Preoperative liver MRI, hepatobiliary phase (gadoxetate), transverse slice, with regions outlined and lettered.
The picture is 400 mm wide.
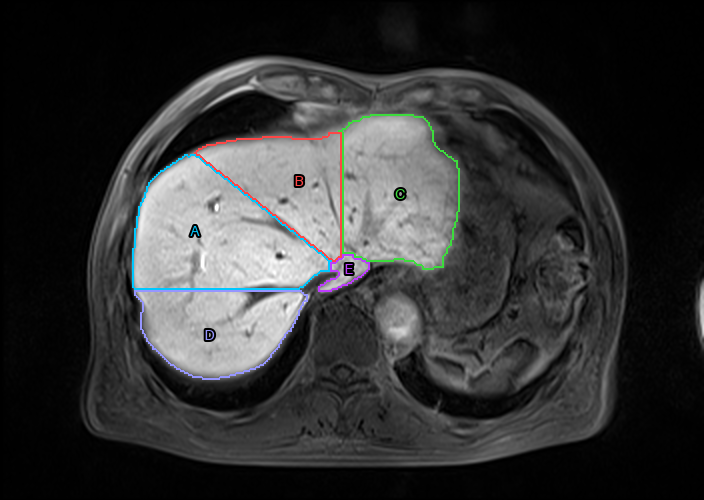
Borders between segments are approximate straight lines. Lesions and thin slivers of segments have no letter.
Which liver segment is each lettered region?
A: S8
B: S4
C: S2
D: S7
E: S1